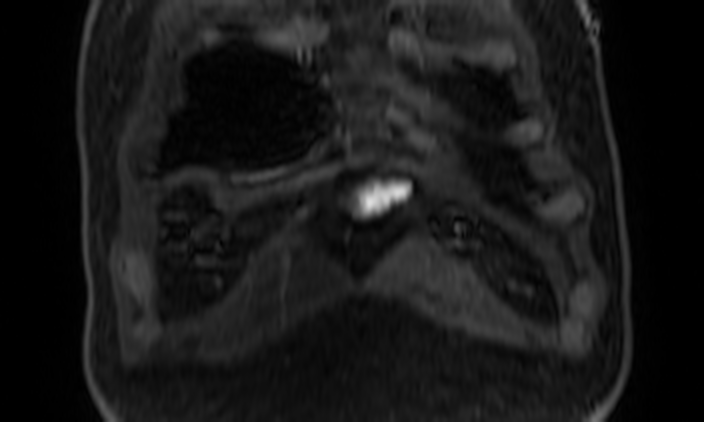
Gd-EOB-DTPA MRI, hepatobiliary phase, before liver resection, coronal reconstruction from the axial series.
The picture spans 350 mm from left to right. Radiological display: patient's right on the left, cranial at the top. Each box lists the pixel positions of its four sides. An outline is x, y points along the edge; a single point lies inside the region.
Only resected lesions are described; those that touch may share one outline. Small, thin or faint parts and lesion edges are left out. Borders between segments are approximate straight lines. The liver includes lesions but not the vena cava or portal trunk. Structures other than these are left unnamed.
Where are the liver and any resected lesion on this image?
Liver: left=360, top=185, right=403, bottom=212.
No lesion that was later resected is cut by this slice.